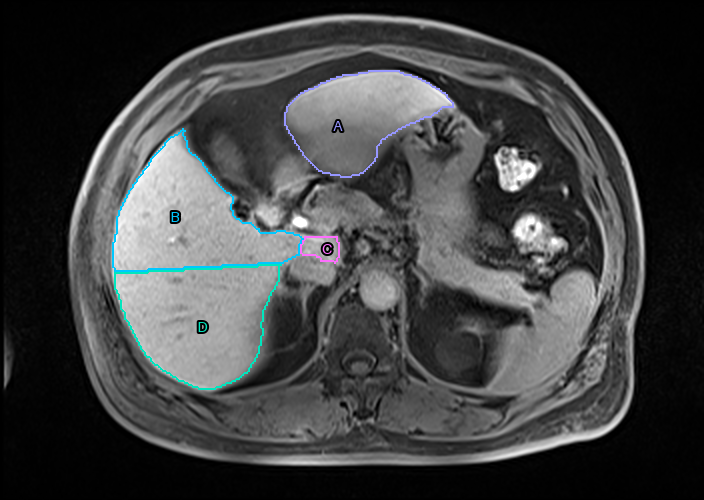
Preoperative liver MRI, hepatobiliary phase (gadoxetate), axial slice, with regions outlined and lettered.
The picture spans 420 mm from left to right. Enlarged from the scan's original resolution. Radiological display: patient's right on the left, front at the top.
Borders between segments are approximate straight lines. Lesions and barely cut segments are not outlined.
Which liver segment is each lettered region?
A: segment III
B: segment V
C: segment I
D: segment VI